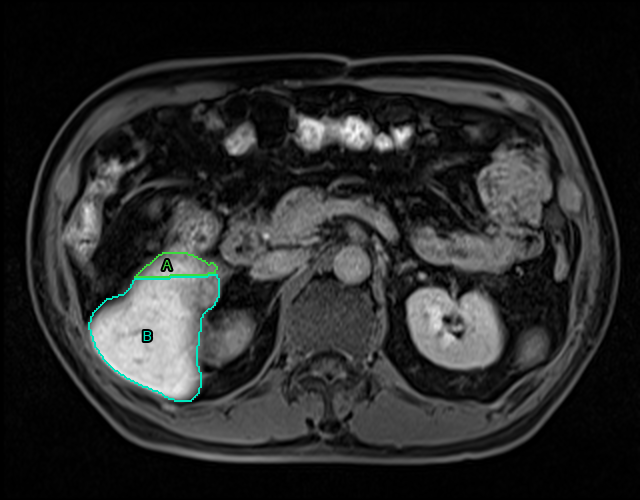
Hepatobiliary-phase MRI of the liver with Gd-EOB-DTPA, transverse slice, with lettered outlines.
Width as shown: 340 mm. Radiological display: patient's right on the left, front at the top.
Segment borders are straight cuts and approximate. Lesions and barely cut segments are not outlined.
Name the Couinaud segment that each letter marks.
A: segment V
B: segment VI